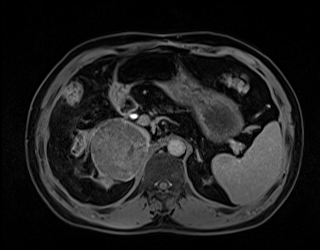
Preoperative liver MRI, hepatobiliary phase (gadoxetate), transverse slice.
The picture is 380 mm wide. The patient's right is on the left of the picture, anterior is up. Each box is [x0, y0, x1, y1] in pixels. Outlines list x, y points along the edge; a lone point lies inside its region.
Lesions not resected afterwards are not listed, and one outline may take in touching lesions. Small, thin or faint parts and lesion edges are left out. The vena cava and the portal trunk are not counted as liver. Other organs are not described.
{"spleen": "[213, 124, 280, 202]", "hepatic lesion": "[92, 120, 146, 179]; longest diameter 73 mm here"}